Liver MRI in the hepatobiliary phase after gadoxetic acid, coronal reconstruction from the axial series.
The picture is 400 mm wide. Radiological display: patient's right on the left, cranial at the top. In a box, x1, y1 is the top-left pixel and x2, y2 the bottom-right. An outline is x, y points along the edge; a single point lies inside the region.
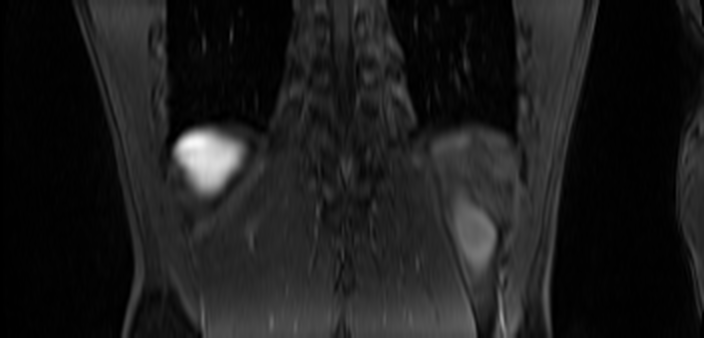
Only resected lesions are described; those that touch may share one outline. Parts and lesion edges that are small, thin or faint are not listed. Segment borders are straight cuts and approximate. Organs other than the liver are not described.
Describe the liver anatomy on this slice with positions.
Segment 6 lies at outline 187,179 229,180 229,183 223,186 221,194 194,194 194,186 184,183. Segment 7 lies at outline 199,127 216,127 219,132 228,132 233,143 245,143 247,151 241,154 245,162 229,170 232,179 189,179 186,173 180,172 182,165 176,162 176,154 172,151 176,138 188,137.
No lesion that was later resected is cut by this slice.